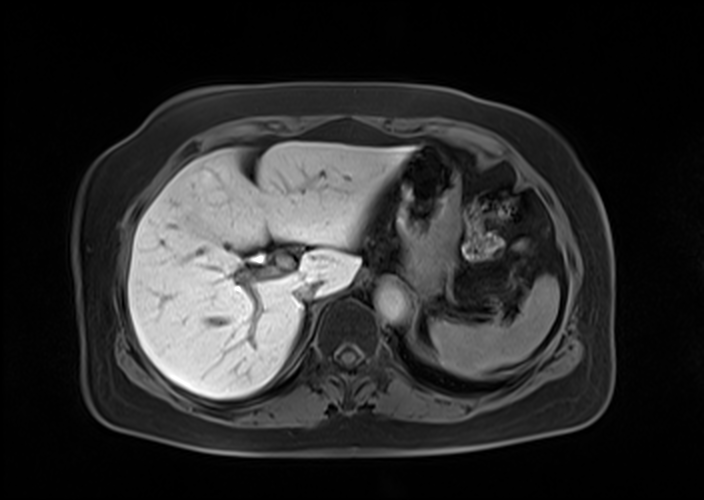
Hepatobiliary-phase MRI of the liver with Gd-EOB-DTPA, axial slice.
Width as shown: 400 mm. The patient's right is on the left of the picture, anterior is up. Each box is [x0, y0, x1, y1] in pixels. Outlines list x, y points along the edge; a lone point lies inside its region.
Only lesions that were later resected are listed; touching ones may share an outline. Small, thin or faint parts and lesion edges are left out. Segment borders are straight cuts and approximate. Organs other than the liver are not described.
Located structures:
- S1: [292, 246, 359, 295]
- S3: [258, 142, 419, 249]
- S4: outline 218,150 239,152 239,169 250,182 259,184 271,210 277,235 268,235 259,243 246,243 150,207 180,170
- S5: outline 148,208 245,242 247,245 237,250 241,263 231,274 233,281 248,294 253,294 258,282 291,276 297,286 293,297 142,345 128,305 128,278 134,236
- S6: outline 292,298 299,302 299,323 287,355 271,379 245,395 210,397 196,393 160,371 142,347
This slice passes through no resected lesion.